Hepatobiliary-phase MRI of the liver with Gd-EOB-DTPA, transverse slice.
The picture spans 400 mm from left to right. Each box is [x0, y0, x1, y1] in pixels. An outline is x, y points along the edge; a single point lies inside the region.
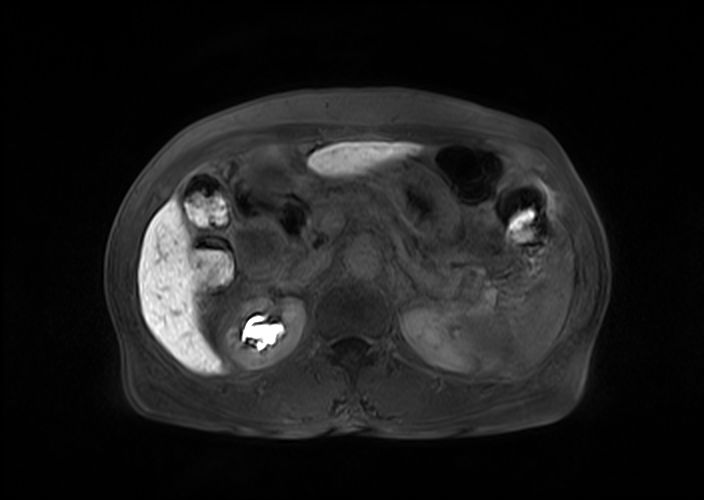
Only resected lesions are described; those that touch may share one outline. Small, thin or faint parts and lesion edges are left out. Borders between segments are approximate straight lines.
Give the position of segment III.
Outline 338,142 413,142 419,147 411,155 394,157 359,173 316,173 308,167 308,158 314,152.
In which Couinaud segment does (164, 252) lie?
Segment V.
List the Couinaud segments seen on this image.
Segments III, V and VI.
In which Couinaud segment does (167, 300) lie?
Segment VI.
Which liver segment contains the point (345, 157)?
Segment III.